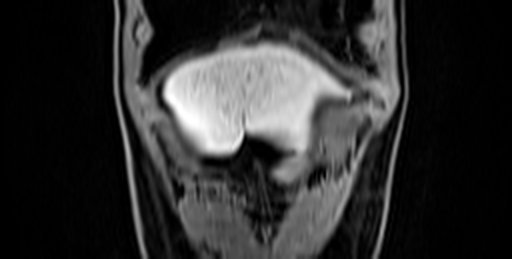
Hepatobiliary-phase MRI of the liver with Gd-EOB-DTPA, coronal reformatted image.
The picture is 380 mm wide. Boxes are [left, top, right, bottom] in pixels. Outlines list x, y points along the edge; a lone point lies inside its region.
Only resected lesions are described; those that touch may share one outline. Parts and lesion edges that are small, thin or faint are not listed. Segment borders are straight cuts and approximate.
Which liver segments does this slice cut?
Segments II, III, IV, V and VIII.
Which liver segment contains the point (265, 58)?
Segment II.
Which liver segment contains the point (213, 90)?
Segment IV.
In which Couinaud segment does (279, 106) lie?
Segment III.